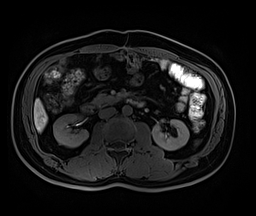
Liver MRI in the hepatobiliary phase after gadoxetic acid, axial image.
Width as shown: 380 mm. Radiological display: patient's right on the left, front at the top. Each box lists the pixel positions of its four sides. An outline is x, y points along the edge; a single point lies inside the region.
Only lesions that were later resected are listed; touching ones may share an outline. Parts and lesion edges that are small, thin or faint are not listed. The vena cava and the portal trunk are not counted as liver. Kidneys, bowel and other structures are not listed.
The liver is seen at left=34, top=99, right=46, bottom=131. The right paraspinal muscle group occupies left=68, top=147, right=116, bottom=177. The left paraspinal muscle group is seen at left=123, top=152, right=173, bottom=179.